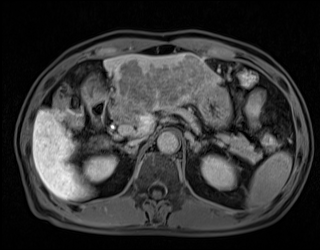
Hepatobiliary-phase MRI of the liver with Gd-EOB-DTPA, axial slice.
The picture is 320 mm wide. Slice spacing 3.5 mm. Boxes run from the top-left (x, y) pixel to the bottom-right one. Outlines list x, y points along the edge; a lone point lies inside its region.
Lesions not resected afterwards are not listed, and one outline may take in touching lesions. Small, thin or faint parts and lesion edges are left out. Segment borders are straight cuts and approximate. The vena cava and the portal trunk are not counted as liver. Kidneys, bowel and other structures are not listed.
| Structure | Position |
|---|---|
| liver | (32, 109) to (97, 200) and (104, 52) to (221, 135) |
| spleen | (247, 154) to (290, 205) |
| right back muscle group (paraspinal) | (78, 198) to (154, 225) |
| left back muscle group (paraspinal) | (159, 200) to (235, 228) |
| liver lesion | (116, 54) to (217, 115); lying in segment III; longest diameter 102 mm here; hypointense to the surrounding liver |